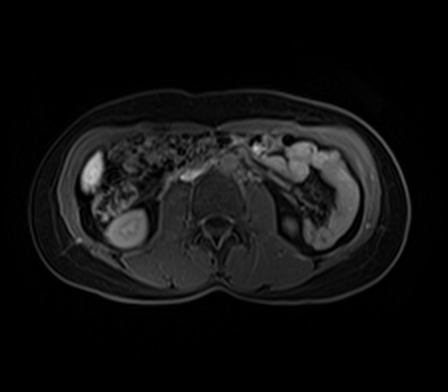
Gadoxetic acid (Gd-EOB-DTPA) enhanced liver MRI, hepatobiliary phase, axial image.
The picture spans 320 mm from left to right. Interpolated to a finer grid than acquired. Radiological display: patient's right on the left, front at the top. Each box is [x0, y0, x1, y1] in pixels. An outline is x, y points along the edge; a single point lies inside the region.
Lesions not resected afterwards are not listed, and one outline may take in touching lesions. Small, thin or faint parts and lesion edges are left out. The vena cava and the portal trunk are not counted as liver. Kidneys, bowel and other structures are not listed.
The liver lies at outline 96,154 99,154 99,157 101,158 101,173 99,174 97,181 91,187 86,189 84,187 84,182 82,181 82,176 84,175 84,170 86,169 88,162. The right back muscle group (paraspinal) is seen at outline 166,234 177,236 177,247 186,258 190,257 192,246 209,254 211,273 203,283 195,287 176,287 170,279 165,287 156,287 142,281 120,261 122,254 132,250 143,250 147,254. The left back muscle group (paraspinal) is seen at outline 260,236 273,236 309,258 313,264 311,273 301,283 287,287 272,287 269,283 255,287 236,285 226,273 228,256 236,246 245,246 247,251 251,252.